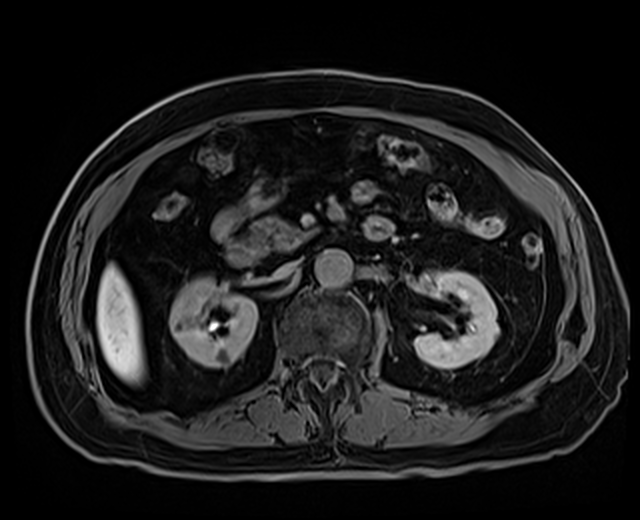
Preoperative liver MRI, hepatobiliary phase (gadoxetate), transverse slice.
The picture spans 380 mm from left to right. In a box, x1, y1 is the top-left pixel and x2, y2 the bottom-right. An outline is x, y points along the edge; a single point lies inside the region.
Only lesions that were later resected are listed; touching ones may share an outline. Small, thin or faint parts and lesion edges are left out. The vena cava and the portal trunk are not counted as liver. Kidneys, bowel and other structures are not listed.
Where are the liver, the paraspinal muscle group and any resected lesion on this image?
Liver: x1=96 y1=264 x2=143 y2=383. Right paraspinal muscle group: x1=182 y1=398 x2=317 y2=445. The left paraspinal muscle group occupies x1=334 y1=392 x2=473 y2=447.
This slice passes through no resected lesion.